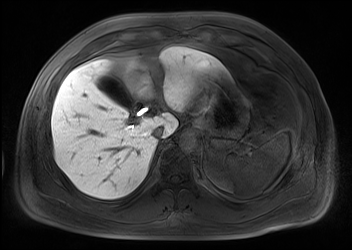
Preoperative liver MRI, hepatobiliary phase (gadoxetate), axial image.
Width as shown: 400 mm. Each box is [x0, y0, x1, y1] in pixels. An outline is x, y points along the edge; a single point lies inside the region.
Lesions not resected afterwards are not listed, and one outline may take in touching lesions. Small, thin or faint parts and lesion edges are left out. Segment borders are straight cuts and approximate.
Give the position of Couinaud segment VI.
Outline 150,137 155,138 157,142 149,166 149,171 131,192 118,198 99,198 81,191 59,166 110,149 114,149 116,147 122,147 130,143 142,141.
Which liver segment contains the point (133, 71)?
Couinaud segment IV.
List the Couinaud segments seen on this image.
Couinaud segments I, III, IV, V and VI.